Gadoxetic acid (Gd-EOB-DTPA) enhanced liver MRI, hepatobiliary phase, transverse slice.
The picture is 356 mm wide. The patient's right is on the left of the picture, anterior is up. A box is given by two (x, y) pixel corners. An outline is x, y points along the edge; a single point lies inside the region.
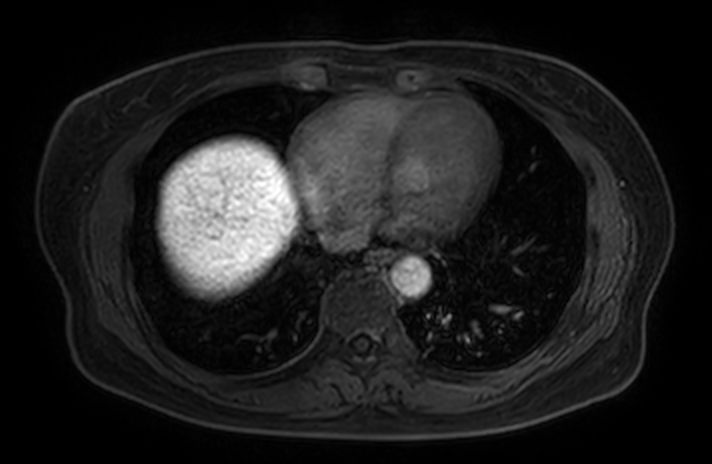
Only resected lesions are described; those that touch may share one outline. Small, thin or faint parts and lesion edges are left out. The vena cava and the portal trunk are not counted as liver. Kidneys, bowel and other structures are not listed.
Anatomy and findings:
- Liver: outline (222, 142) (249, 142) (271, 154) (293, 204) (293, 225) (283, 245) (257, 275) (231, 291) (214, 295) (200, 293) (184, 281) (164, 243) (160, 216) (164, 184) (174, 168) (190, 154)
No resected lesion lies on this slice.